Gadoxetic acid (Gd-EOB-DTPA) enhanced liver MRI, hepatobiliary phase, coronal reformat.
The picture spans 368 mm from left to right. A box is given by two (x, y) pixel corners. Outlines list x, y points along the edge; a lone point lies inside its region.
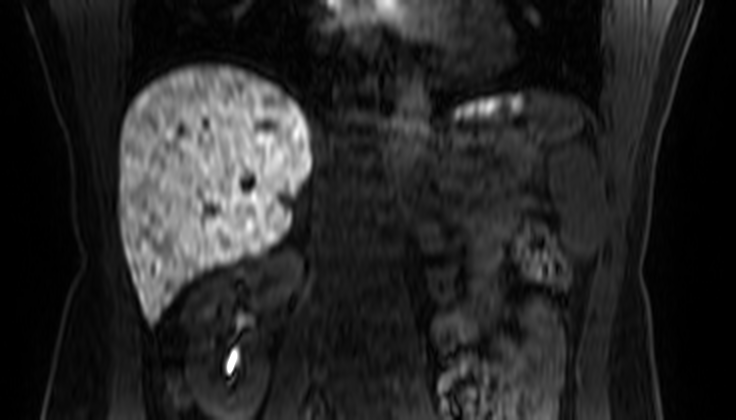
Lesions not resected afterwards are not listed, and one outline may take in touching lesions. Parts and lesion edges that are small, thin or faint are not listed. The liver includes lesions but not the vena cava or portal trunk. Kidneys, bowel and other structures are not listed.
Liver: (118, 64)-(311, 323) and (456, 92)-(589, 143). The spleen occupies (550, 144)-(605, 259). The hepatic lesion occupies outline (503, 100) (507, 101) (507, 106) (511, 112) (515, 113) (514, 115) (495, 115) (494, 114) (492, 109) (500, 108) (502, 106) and box (518, 92)-(589, 143), measuring 36 mm on this slice (largest piece), hypointense relative to the liver.